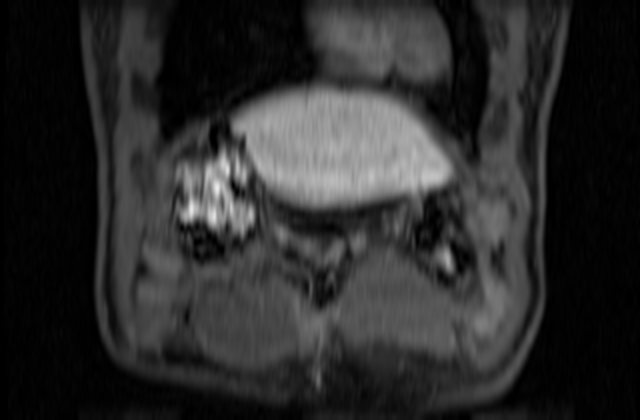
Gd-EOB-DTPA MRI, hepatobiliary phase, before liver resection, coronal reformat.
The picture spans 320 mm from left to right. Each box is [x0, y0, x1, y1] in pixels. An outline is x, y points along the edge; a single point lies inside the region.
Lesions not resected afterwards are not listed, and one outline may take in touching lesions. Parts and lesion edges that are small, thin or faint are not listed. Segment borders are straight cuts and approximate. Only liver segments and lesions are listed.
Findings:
- Segment II: outline 295,91 376,91 379,98 394,98 397,105 412,112 425,127 427,139 248,139 249,133 264,133 275,119 284,117
- Segment III: [248, 140, 447, 209]
- Segment IV: outline 289,91 293,92 293,96 285,106 283,117 275,118 264,132 249,132 245,139 242,132 236,131 234,120 240,119 243,112 248,112 251,105 262,105 265,98 286,98